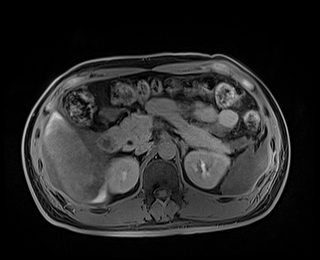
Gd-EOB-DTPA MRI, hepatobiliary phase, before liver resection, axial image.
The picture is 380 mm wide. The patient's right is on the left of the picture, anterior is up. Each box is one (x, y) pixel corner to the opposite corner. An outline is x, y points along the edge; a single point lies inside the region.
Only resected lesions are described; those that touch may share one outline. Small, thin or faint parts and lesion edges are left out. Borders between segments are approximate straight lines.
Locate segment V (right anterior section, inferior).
Outline 54,114 57,114 63,121 67,122 74,128 83,141 87,150 95,156 97,158 96,159 53,164 50,154 45,145 44,136 47,125.
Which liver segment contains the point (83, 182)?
Segment VI (right posterior section, inferior).
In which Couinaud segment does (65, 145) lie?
Segment V (right anterior section, inferior).
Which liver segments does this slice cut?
Segments V and VI.
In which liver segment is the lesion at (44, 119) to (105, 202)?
Segments V and VI.
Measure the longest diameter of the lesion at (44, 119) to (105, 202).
About 108 mm.
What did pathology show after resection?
Hepatocellular carcinoma.